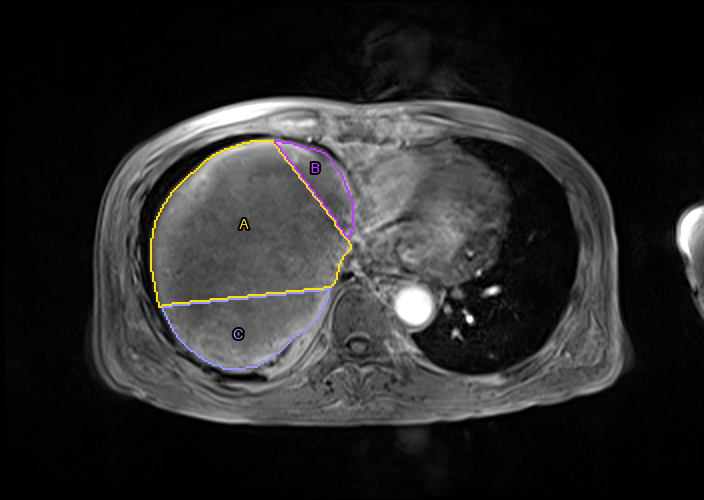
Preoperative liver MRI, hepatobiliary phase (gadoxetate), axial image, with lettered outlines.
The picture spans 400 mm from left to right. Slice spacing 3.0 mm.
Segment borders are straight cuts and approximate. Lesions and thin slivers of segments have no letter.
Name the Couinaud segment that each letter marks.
A: segment VIII (right anterior section, superior)
B: segment IV (left medial section)
C: segment VII (right posterior section, superior)